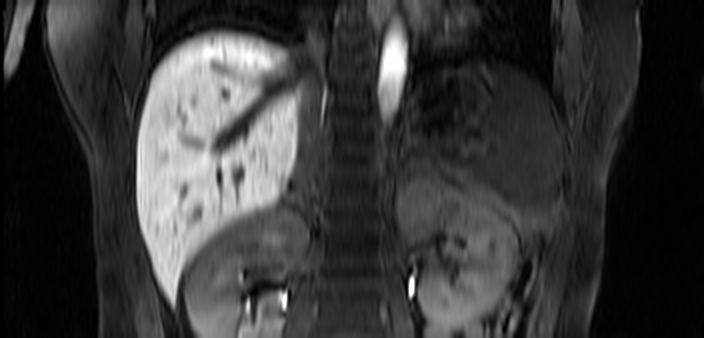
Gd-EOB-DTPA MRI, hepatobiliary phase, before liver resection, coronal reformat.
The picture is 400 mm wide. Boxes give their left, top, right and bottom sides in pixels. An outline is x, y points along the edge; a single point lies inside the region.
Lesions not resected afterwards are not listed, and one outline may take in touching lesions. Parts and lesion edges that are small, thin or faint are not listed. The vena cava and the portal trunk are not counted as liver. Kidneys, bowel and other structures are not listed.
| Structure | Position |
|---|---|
| liver | left=134, top=26, right=299, bottom=311 |
| spleen | left=488, top=79, right=559, bottom=205 |
No resected lesion lies on this slice.